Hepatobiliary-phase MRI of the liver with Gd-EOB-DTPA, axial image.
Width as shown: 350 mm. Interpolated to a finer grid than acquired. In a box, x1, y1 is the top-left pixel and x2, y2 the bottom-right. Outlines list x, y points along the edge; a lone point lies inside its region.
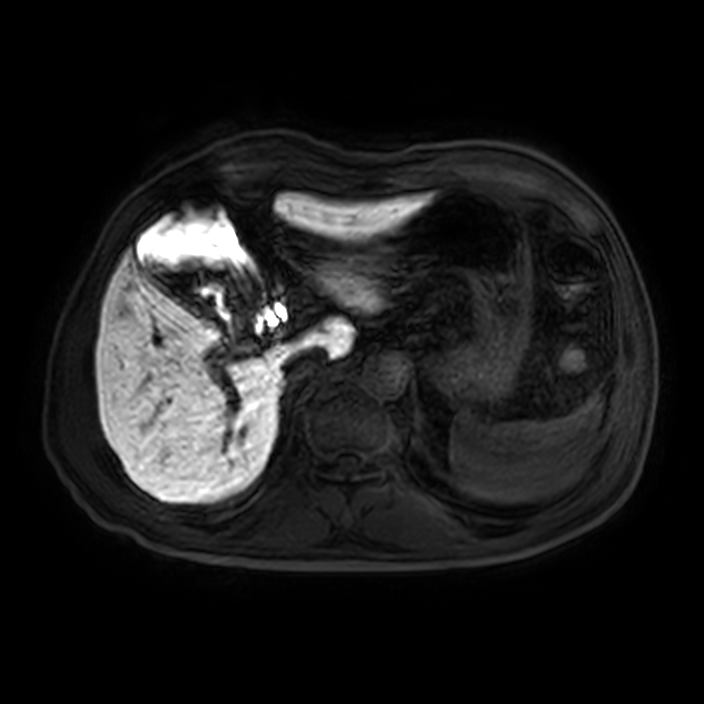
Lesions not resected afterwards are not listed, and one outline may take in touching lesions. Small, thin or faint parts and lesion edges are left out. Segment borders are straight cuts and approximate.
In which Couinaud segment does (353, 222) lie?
S3.
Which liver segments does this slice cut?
S1, S3, S5 and S6.
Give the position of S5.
Outline 132,248 139,277 148,288 216,336 242,348 287,350 279,365 210,373 199,381 100,399 96,346 102,323 102,298.
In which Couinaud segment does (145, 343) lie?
S5.
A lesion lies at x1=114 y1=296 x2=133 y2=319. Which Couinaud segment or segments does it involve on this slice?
S5.
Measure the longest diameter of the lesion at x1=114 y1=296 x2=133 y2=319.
About 12 mm.